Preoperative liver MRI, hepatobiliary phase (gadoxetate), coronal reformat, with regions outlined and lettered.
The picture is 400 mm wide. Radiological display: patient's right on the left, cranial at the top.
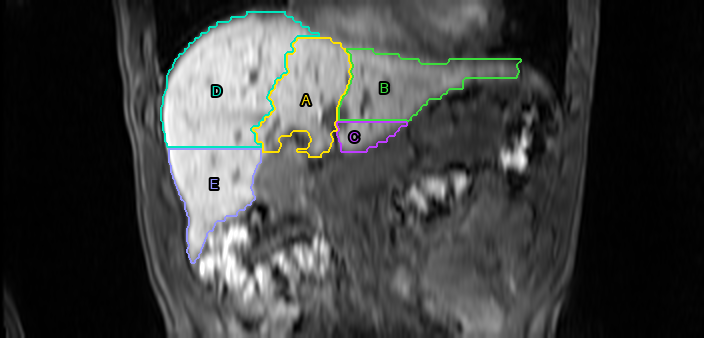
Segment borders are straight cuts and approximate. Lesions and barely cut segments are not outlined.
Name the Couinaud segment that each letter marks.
A: segment IV (left medial section)
B: segment II (left lateral section, superior)
C: segment III (left lateral section, inferior)
D: segment VIII (right anterior section, superior)
E: segment V (right anterior section, inferior)